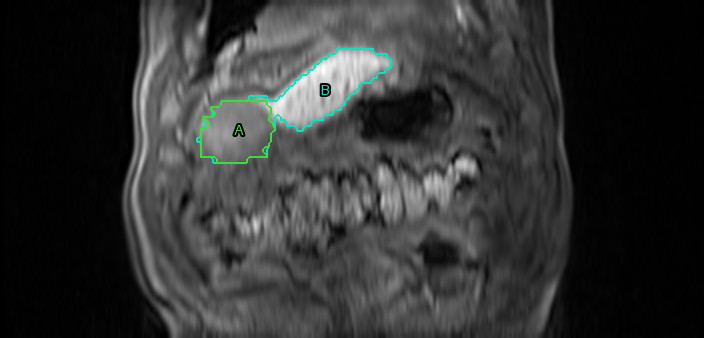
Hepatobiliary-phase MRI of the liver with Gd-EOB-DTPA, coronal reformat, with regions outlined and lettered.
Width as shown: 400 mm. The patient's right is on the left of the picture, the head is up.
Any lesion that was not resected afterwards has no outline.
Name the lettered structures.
A: lesion (later resected)
B: liver